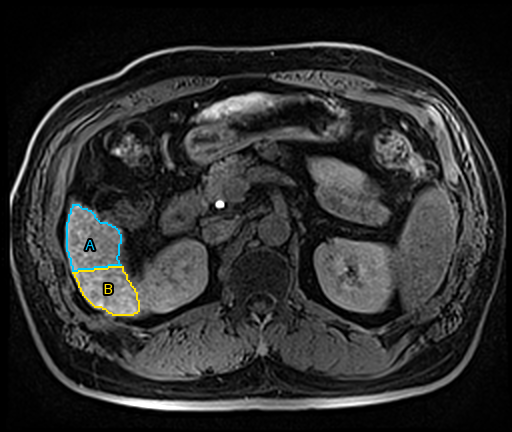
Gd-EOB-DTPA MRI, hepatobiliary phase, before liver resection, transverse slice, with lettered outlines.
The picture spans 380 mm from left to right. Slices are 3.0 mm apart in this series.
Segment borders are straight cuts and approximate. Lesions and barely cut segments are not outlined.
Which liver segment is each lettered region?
A: S5
B: S6